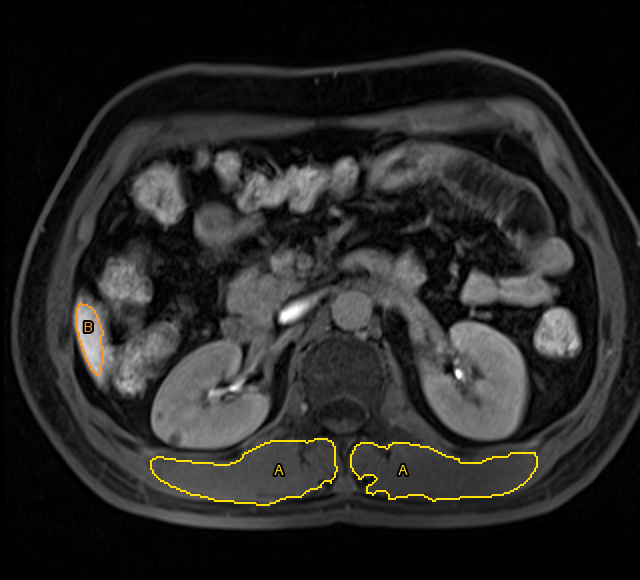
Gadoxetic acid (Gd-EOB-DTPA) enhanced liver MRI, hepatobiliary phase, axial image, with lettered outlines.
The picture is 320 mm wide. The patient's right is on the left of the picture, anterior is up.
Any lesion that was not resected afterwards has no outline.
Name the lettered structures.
A: paraspinal musculature
B: liver